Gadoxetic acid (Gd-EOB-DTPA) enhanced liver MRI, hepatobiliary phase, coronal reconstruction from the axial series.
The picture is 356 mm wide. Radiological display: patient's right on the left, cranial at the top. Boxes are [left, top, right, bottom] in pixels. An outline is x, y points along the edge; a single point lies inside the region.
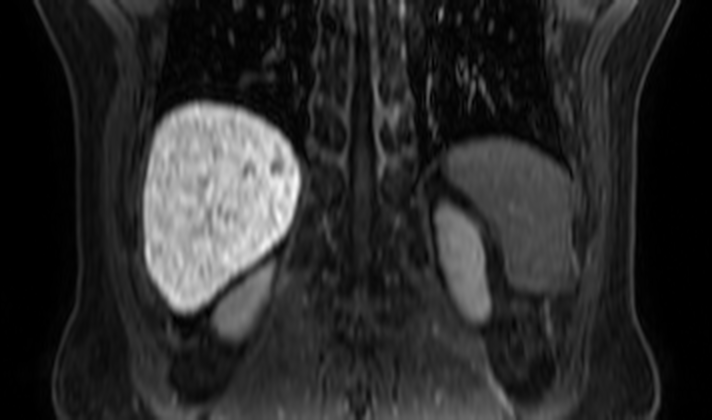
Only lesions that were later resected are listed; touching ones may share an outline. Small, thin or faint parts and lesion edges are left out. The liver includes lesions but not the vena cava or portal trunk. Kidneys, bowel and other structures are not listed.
Findings:
- Liver: [144, 104, 299, 311]
- Spleen: [448, 144, 569, 291]